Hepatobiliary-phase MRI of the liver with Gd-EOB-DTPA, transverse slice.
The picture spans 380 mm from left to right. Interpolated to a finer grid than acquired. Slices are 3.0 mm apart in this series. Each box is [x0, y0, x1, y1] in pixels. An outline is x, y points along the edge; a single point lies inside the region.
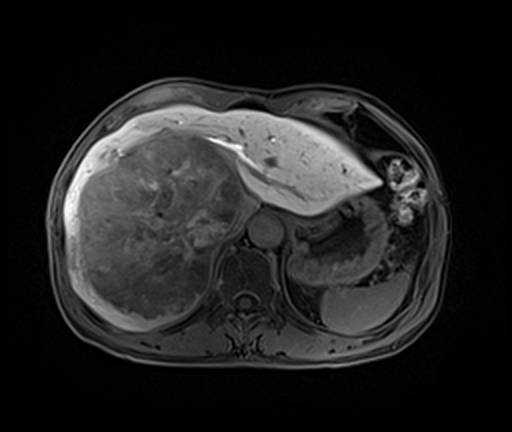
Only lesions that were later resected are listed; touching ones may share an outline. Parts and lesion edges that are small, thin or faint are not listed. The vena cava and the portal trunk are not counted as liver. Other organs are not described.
Located structures:
- Liver: outline 168,104 199,104 214,112 265,110 293,118 341,142 385,183 354,191 345,201 317,215 300,215 248,191 242,177 243,195 257,200 259,209 247,219 238,217 217,246 209,285 201,299 185,315 163,325 120,327 70,285 66,196 98,140 125,128 136,116
- Spleen: outline 406,264 411,264 413,269 409,274 405,293 383,319 359,331 338,331 326,323 320,311 320,302 332,288 367,290 379,286 380,282 387,282 394,274 401,272
- Liver lesion: outline 176,130 207,136 229,158 243,186 241,207 233,227 215,250 209,285 201,299 185,315 171,321 136,319 106,303 84,279 80,265 82,190 94,176 111,168 116,156 138,138; measuring 146 mm on this slice; hypointense relative to the liver